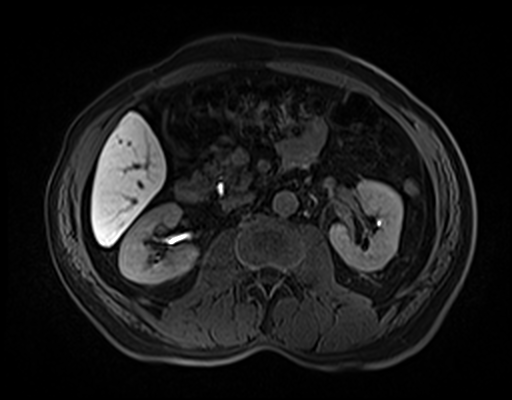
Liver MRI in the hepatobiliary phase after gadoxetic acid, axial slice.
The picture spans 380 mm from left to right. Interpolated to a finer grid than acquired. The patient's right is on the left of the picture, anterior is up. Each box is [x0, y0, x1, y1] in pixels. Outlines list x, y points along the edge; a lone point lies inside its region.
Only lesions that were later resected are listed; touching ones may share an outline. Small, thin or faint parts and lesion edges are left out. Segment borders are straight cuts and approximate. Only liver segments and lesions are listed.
{"segment 5": "outline 128,114 137,114 155,136 165,160 163,183 159,189 94,191 94,178 100,154 108,138", "segment 6": "outline 132,190 157,191 111,245 102,245 96,239 92,227 92,192"}
This slice passes through no resected lesion.